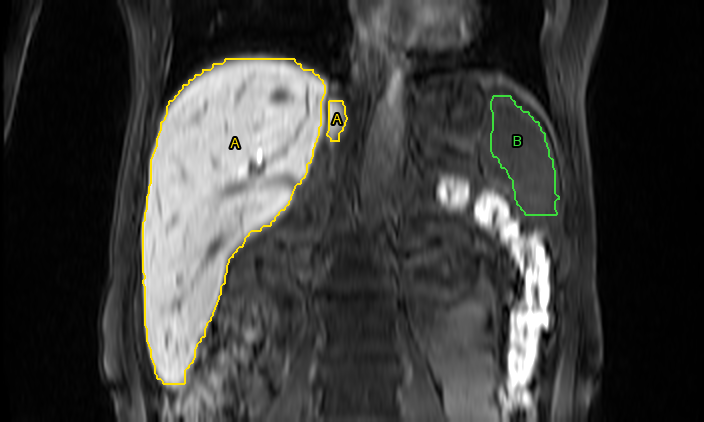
Hepatobiliary-phase MRI of the liver with Gd-EOB-DTPA, coronal reformatted image, with lettered outlines.
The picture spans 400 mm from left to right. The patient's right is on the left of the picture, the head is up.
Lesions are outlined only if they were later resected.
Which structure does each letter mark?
A: liver
B: spleen